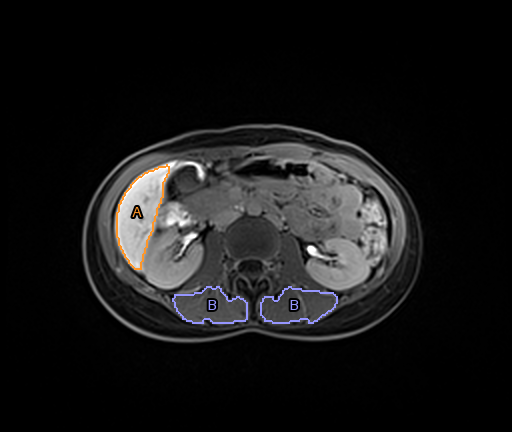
Liver MRI in the hepatobiliary phase after gadoxetic acid, axial slice, with regions outlined and lettered.
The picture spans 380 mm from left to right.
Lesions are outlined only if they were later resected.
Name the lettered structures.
A: liver
B: back muscle group (paraspinal)